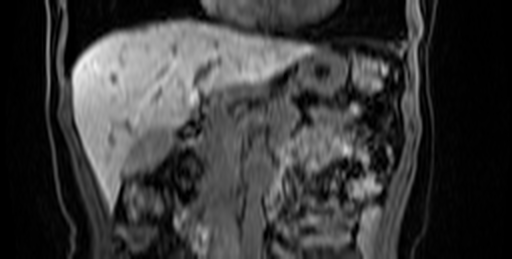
Gd-EOB-DTPA MRI, hepatobiliary phase, before liver resection, coronal reconstruction from the axial series.
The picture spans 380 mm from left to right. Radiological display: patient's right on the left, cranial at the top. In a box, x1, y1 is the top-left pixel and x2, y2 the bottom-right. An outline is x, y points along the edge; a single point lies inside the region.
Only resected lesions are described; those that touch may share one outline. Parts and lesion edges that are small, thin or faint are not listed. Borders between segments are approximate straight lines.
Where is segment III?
Outline 210,69 275,69 275,71 264,80 255,80 252,84 229,84 226,88 213,88 210,92 205,92 200,88 200,82 208,75.
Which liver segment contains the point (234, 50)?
Segment II.
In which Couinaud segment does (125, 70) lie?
Segment VIII.
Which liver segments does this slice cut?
Segments II, III, IV, V and VIII.